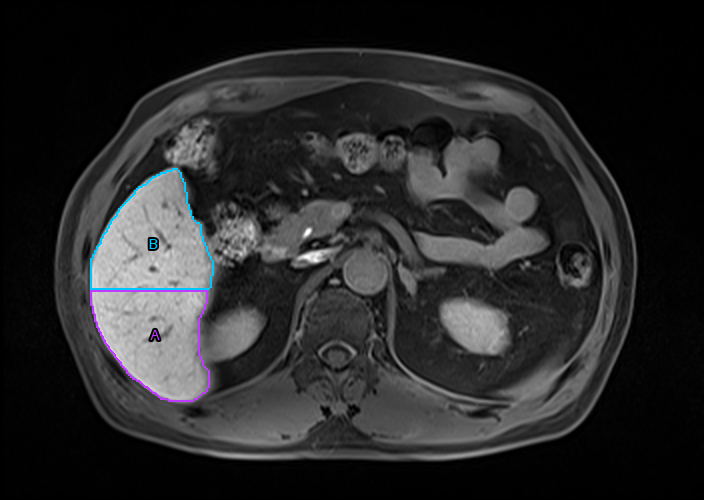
Hepatobiliary-phase MRI of the liver with Gd-EOB-DTPA, transverse slice, with regions outlined and lettered.
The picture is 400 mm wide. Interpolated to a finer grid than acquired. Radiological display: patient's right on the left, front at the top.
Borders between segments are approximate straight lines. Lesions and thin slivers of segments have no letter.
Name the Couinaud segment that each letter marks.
A: segment VI
B: segment V